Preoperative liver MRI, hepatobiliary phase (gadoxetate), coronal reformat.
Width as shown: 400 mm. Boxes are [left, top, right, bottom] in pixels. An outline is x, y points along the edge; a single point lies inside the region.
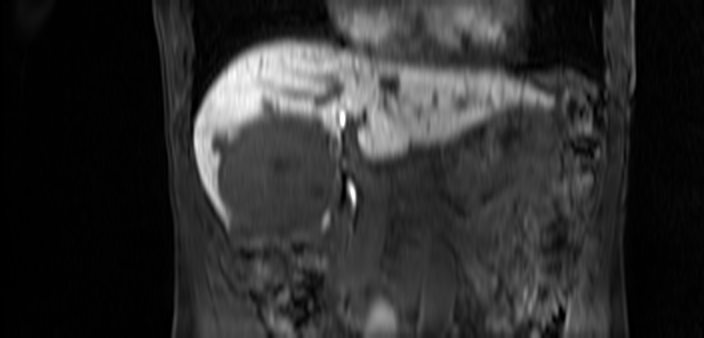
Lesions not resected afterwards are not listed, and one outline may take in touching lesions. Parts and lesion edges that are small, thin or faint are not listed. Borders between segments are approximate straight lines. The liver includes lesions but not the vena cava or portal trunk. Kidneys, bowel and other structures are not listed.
Liver: outline 277,37 326,42 371,63 498,69 521,85 535,85 555,104 515,99 444,142 410,142 401,157 361,152 362,117 345,115 335,122 341,128 337,215 323,217 318,237 257,237 250,247 235,247 202,178 196,122 212,85 234,59 257,42. Lesion 1 lies at outline 279,111 312,111 335,133 339,194 319,217 318,237 257,237 250,247 235,247 228,241 230,212 218,194 220,154 214,143 217,137 231,142 249,121, located in segment V, measuring 88 mm on this slice, darker than the surrounding parenchyma. Lesion 2 occupies outline 299,58 308,58 309,59 309,67 308,68 299,68 298,67 298,59, lying in segment VIII, measuring 8 mm on this slice.